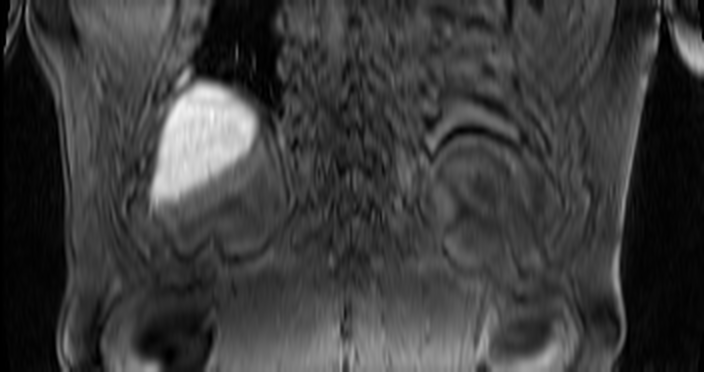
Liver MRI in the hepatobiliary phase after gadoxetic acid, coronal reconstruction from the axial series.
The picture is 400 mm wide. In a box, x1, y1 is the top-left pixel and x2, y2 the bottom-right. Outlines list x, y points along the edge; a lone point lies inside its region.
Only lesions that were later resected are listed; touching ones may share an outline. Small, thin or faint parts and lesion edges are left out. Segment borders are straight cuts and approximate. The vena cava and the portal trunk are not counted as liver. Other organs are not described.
Liver: outline 199,81 216,81 225,93 240,93 245,105 259,111 251,135 251,155 225,168 218,179 207,179 194,191 183,191 176,202 151,208 148,193 156,178 154,164 160,161 162,143 158,135 162,123 170,120 166,111 179,93 194,93.
This slice passes through no resected lesion.